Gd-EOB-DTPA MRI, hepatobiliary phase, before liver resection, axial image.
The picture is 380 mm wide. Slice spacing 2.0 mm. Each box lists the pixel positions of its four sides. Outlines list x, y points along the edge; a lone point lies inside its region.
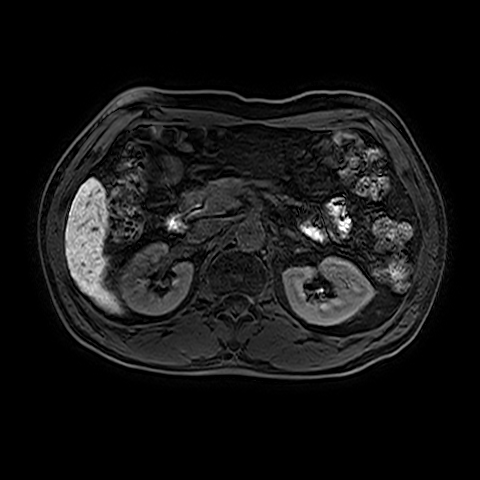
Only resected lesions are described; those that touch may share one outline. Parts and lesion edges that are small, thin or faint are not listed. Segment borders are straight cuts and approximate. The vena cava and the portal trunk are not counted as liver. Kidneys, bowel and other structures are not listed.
{"liver": "outline (91, 178) (95, 179) (103, 190) (106, 210) (101, 241) (101, 255) (105, 261) (102, 285) (117, 302) (118, 312) (105, 309) (81, 289) (71, 274) (66, 255) (66, 229) (70, 209) (80, 187)", "right back muscle group (paraspinal)": "outline (195, 316) (205, 316) (211, 324) (219, 320) (229, 331) (230, 338) (226, 344) (220, 337) (222, 347) (209, 358) (204, 355) (174, 361) (143, 358) (128, 346) (134, 339) (150, 333) (162, 332) (159, 336) (164, 337) (183, 321)", "left back muscle group (paraspinal)": "outline (272, 318) (284, 319) (313, 339) (334, 345) (339, 356) (333, 362) (317, 367) (280, 365) (267, 358) (252, 356) (246, 349) (246, 343) (240, 340) (242, 325) (245, 322) (259, 323)"}
No lesion that was later resected is cut by this slice.